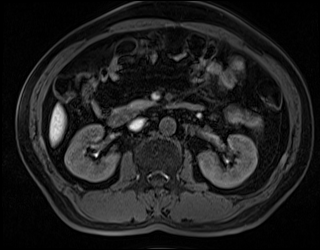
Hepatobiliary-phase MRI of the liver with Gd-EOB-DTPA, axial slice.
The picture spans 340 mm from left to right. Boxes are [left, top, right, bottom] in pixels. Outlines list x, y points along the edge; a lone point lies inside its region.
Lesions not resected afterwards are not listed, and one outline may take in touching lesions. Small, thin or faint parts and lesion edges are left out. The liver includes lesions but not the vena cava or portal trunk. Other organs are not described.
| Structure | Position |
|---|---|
| liver | [49, 102, 65, 147] |
| right paraspinal musculature | [81, 189, 156, 222] |
| left paraspinal musculature | [163, 191, 234, 222] |